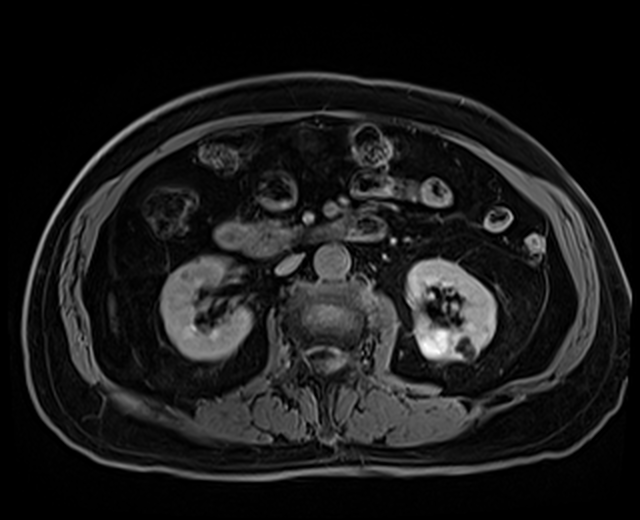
Liver MRI in the hepatobiliary phase after gadoxetic acid, transverse slice.
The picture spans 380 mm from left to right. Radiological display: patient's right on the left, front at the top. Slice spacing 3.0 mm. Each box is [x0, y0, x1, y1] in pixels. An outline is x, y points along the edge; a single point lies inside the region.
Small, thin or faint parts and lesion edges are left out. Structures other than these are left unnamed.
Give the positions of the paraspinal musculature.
The right paraspinal musculature is seen at [198, 390, 317, 441]. The left paraspinal musculature lies at [334, 388, 463, 447].